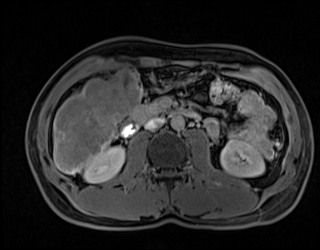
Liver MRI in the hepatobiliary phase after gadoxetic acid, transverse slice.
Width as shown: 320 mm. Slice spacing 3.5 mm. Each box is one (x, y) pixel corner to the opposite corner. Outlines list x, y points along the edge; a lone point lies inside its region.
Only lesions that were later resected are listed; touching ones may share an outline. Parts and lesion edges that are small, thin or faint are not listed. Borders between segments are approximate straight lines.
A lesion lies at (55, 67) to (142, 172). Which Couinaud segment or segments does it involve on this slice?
Segment V with extension into segment VI.
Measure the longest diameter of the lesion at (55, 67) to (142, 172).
About 127 mm.
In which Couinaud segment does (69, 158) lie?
Segment VI.
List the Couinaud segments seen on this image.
Segments V and VI.